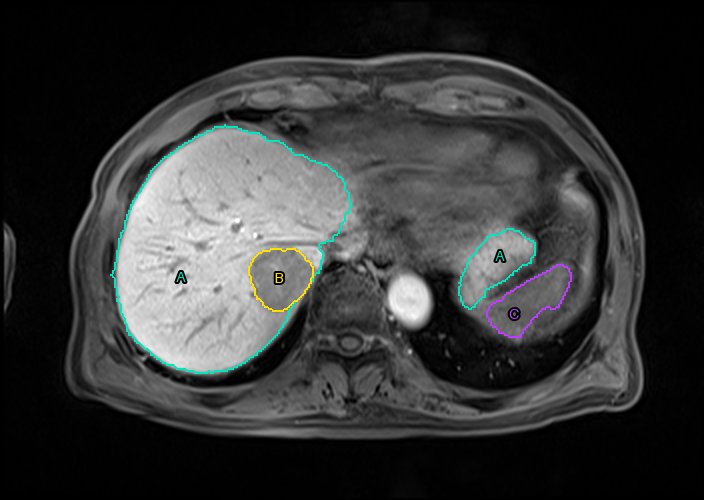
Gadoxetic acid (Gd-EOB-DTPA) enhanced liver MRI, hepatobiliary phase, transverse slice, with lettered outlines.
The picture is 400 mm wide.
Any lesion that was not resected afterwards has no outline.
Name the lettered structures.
A: liver
B: liver lesion (later resected)
C: spleen